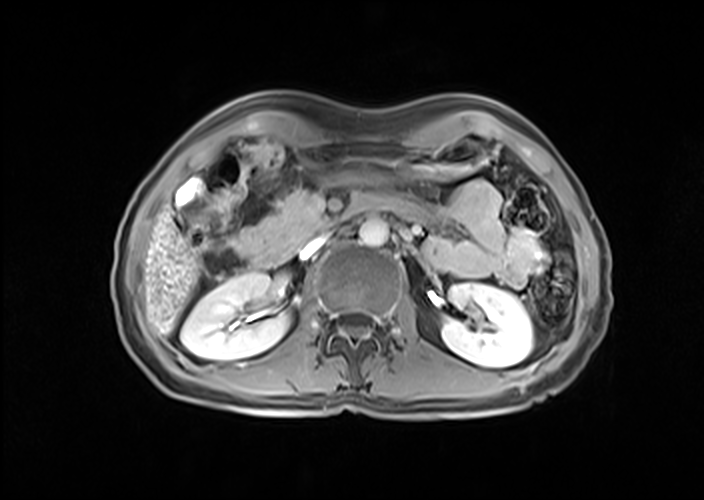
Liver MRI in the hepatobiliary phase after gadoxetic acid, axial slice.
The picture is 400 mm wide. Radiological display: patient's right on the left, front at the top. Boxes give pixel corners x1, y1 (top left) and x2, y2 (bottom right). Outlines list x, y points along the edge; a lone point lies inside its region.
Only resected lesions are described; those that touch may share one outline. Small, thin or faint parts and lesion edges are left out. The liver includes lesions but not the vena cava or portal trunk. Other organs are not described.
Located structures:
- Liver: x1=146 y1=208 x2=197 y2=333
- Right paraspinal muscle group: x1=212 y1=350 x2=347 y2=395
- Left paraspinal muscle group: x1=362 y1=354 x2=503 y2=399